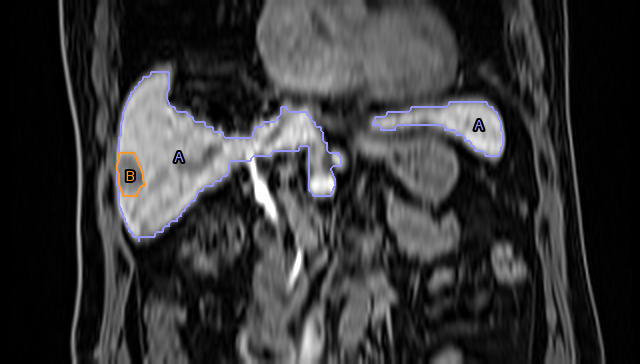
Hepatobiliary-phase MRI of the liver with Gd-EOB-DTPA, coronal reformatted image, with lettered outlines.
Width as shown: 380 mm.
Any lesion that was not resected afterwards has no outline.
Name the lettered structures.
A: liver
B: liver lesion (later resected)